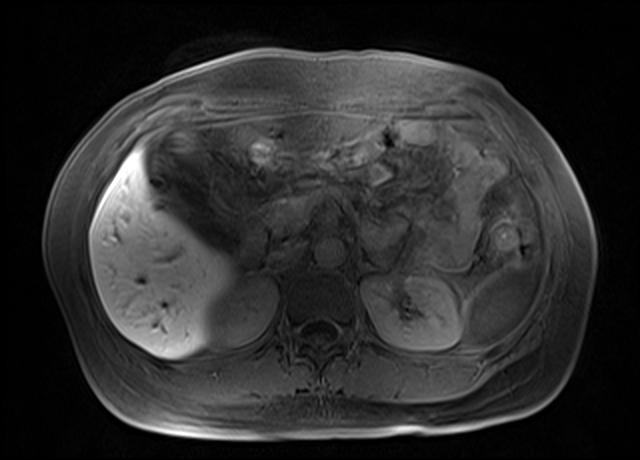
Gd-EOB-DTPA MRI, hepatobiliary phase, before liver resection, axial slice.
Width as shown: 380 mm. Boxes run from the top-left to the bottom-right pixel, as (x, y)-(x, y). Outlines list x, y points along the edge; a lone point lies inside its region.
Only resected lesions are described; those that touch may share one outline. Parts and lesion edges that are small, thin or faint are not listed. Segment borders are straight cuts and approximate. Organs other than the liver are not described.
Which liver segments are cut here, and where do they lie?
Segment 5 is seen at outline (132, 154) (139, 154) (141, 158) (153, 207) (183, 226) (215, 256) (219, 267) (175, 261) (92, 263) (92, 220) (106, 190). Segment 6 is seen at outline (144, 262) (175, 262) (217, 268) (225, 278) (221, 289) (207, 306) (203, 343) (185, 355) (162, 357) (144, 349) (128, 339) (104, 309) (96, 289) (92, 264).